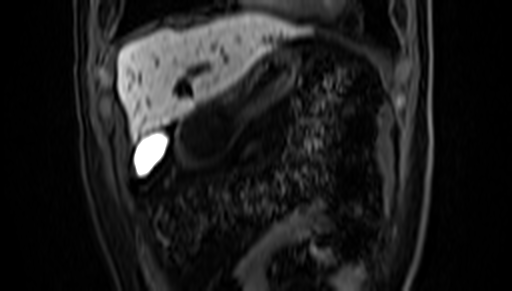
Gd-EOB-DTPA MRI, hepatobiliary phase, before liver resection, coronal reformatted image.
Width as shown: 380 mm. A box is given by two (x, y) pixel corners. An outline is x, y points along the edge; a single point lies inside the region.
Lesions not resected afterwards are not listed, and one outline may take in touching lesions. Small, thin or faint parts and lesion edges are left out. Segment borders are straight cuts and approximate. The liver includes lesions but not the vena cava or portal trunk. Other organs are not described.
The liver lies at outline (241, 12) (266, 12) (288, 24) (308, 24) (313, 35) (281, 39) (258, 56) (238, 80) (206, 100) (197, 100) (183, 116) (157, 128) (132, 132) (118, 91) (118, 57) (124, 45) (163, 28) (183, 32).
No lesion that was later resected is cut by this slice.